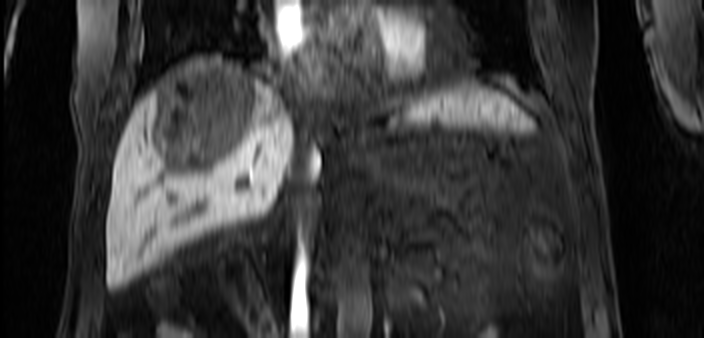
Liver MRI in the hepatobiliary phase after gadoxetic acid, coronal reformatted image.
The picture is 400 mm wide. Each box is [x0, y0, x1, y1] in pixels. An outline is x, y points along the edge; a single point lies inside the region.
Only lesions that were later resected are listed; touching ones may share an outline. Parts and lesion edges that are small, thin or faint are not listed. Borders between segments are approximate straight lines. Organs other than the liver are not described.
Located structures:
- Couinaud segment I: outline 313,148 318,148 319,149 319,157 321,159 321,172 317,175 316,179 309,179 306,172 306,165 310,162 310,154
- Couinaud segment II: outline 444,85 487,85 489,90 508,95 515,106 531,117 535,141 515,142 512,136 495,136 492,131 445,131 442,120 413,120 410,126 404,120 390,120 409,100 434,95
- Couinaud segment V: outline 114,180 281,183 273,202 275,209 264,221 213,231 200,242 169,252 164,263 135,274 121,289 106,289 106,217
- Couinaud segment VIII: outline 199,53 226,58 281,101 291,128 291,151 285,167 279,170 283,178 114,179 118,143 138,101 177,63 190,63
- Focal liver lesion: outline 199,53 212,53 241,74 252,74 261,98 237,146 213,165 212,173 181,173 168,167 154,141 152,122 158,109 154,91 166,88 170,70 177,63 190,63; located in Couinaud segment VIII; measuring 71 mm on this slice; hypointense to the surrounding liver